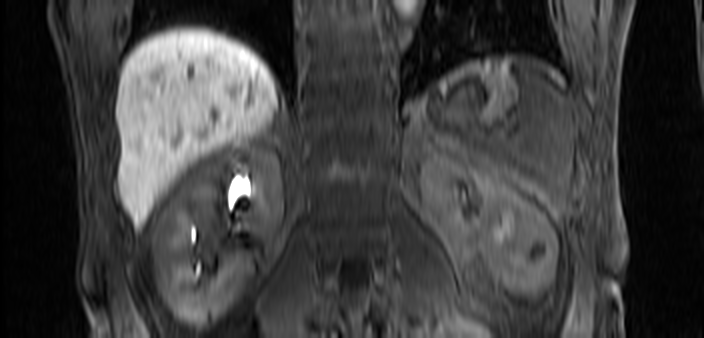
Gadoxetic acid (Gd-EOB-DTPA) enhanced liver MRI, hepatobiliary phase, coronal reformatted image.
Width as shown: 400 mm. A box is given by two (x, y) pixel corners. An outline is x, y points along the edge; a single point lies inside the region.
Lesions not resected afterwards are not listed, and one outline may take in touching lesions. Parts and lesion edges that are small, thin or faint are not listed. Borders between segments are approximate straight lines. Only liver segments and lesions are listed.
S6 is seen at outline (119, 121) (266, 121) (267, 125) (254, 136) (245, 136) (242, 142) (215, 147) (212, 152) (205, 152) (203, 157) (189, 163) (161, 191) (149, 207) (145, 220) (137, 226) (120, 194) (118, 170) (122, 138). S7: outline (177, 26) (200, 26) (203, 32) (218, 32) (221, 37) (249, 48) (265, 64) (273, 80) (277, 104) (271, 120) (117, 121) (120, 80) (130, 54) (157, 32) (174, 32).
No lesion that was later resected is cut by this slice.